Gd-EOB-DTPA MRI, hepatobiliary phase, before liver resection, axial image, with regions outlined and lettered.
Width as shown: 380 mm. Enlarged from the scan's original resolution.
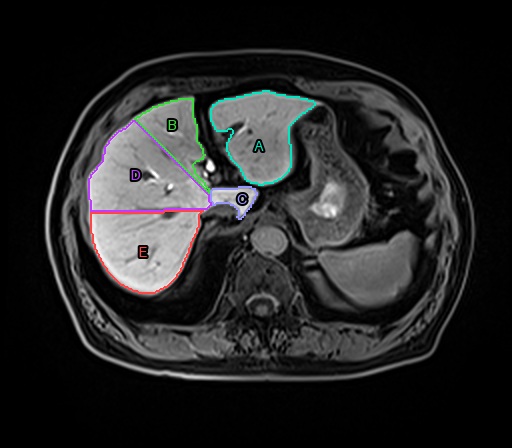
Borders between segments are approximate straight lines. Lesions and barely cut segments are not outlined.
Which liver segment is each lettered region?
A: segment III
B: segment IV
C: segment I
D: segment VIII
E: segment VII